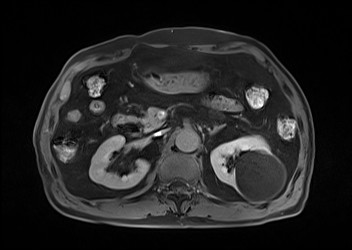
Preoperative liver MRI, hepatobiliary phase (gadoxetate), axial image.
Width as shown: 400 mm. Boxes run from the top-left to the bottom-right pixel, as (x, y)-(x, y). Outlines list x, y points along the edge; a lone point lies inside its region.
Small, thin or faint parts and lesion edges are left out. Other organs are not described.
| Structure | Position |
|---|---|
| right paraspinal muscle group | (97, 198)-(177, 218) |
| left paraspinal muscle group | (182, 199)-(266, 220) |